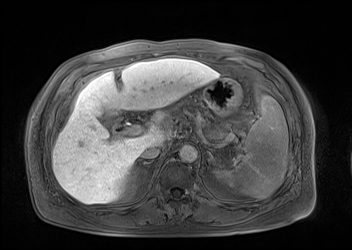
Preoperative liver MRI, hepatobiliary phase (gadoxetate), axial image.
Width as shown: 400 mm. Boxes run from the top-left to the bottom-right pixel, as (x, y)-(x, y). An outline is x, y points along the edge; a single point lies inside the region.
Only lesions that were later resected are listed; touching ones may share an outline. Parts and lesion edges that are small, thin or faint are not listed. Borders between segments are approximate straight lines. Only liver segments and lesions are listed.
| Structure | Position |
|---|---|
| Couinaud segment I | (159, 131) |
| Couinaud segment III | (146, 86) |
| Couinaud segment IV | (102, 90) |
| Couinaud segment V | (83, 128) |
| Couinaud segment VI | (92, 176) |
| lesion | (156, 116)-(169, 131); lying in Couinaud segment I; 21 mm across on this slice; hypointense to the surrounding liver |